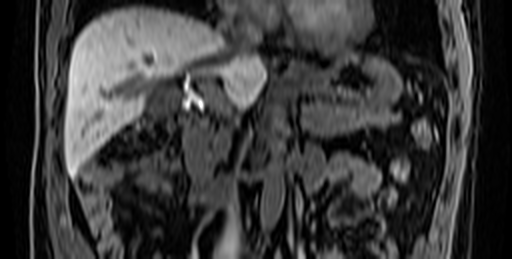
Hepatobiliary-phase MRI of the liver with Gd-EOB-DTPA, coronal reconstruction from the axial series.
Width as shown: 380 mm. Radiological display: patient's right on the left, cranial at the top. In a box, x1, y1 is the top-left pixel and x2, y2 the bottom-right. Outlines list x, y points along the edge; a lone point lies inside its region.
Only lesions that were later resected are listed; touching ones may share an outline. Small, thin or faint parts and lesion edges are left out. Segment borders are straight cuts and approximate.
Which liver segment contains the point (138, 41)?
S8.
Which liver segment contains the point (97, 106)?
S5.
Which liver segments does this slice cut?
S1, S5 and S8.
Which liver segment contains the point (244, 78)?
S1.